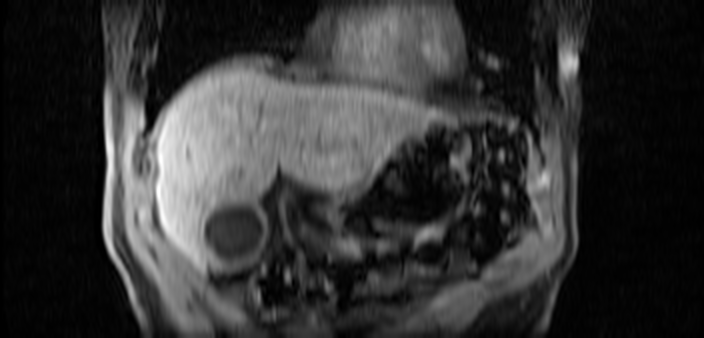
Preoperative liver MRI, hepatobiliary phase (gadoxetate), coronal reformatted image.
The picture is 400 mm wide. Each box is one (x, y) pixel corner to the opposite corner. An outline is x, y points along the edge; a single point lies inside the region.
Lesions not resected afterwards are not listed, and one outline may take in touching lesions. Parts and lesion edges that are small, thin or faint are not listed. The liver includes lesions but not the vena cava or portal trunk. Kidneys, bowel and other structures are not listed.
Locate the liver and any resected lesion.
The liver is seen at outline 237,53 262,53 267,61 257,67 285,85 371,85 438,106 453,120 433,120 418,136 399,136 397,146 381,159 383,167 363,173 348,189 321,189 279,168 256,200 209,210 199,233 205,254 201,274 160,220 160,117 199,74.
This slice passes through no resected lesion.